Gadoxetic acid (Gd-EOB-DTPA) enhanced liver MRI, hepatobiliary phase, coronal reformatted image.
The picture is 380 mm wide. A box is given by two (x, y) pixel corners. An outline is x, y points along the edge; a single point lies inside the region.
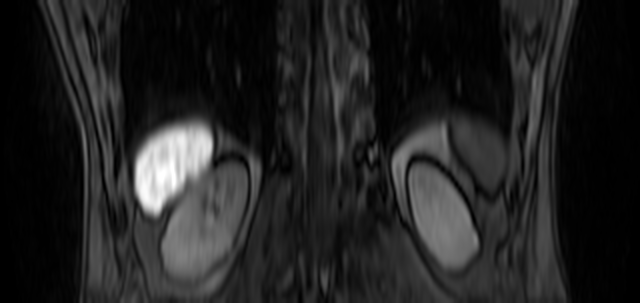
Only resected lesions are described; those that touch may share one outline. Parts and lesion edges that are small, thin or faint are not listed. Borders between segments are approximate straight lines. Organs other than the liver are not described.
{"segment 6": "(136, 126)-(211, 211)"}